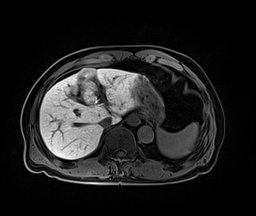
Preoperative liver MRI, hepatobiliary phase (gadoxetate), axial image.
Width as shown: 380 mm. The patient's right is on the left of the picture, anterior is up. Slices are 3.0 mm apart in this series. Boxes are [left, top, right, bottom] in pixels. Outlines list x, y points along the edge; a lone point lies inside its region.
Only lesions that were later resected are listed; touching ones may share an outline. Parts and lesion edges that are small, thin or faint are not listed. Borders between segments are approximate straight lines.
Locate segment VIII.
Outline 56,84 58,84 67,90 68,95 72,99 81,104 89,104 100,112 104,117 96,123 40,124 40,108 43,99 46,93.
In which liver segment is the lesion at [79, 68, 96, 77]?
Segment IV.
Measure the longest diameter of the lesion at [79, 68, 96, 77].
About 26 mm.
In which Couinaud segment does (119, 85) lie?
Segment III.
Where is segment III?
Outline 98,69 116,69 137,74 138,79 132,91 132,96 135,99 136,104 121,114 112,112 109,109 106,89 98,79.
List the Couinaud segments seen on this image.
Segments I, III, IV, VII and VIII.
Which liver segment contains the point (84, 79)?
Segment IV.